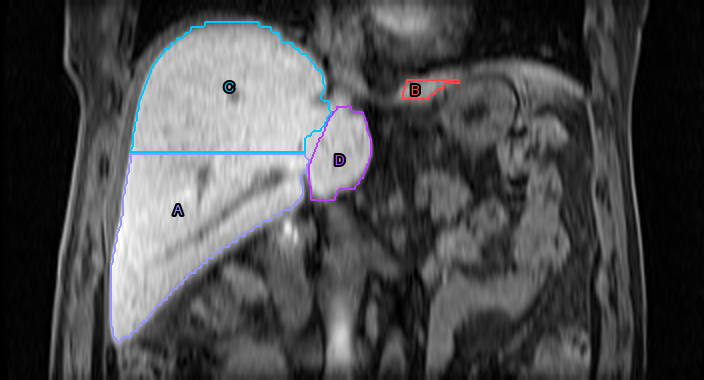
Gadoxetic acid (Gd-EOB-DTPA) enhanced liver MRI, hepatobiliary phase, coronal reconstruction from the axial series, with regions outlined and lettered.
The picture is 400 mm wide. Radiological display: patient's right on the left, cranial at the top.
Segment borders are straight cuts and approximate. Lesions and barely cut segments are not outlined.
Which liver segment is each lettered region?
A: segment V (right anterior section, inferior)
B: segment II (left lateral section, superior)
C: segment VIII (right anterior section, superior)
D: segment I (caudate lobe)